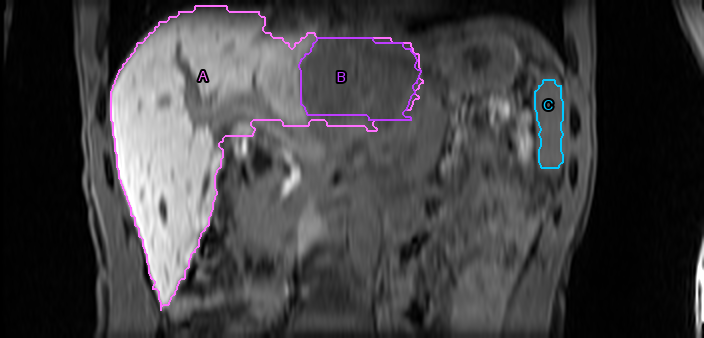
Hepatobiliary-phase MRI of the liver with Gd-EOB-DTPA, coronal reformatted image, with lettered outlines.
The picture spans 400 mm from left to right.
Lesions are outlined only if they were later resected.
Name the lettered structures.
A: liver
B: liver lesion (later resected)
C: spleen